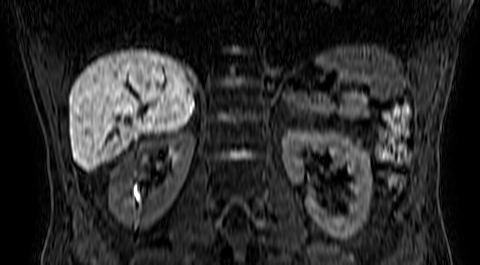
Liver MRI in the hepatobiliary phase after gadoxetic acid, coronal reformat.
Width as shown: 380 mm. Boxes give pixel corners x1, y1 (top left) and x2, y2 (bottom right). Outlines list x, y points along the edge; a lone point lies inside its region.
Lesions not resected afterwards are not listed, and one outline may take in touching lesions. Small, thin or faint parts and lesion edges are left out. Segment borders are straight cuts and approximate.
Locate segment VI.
x1=69 y1=96 x2=193 y2=171.
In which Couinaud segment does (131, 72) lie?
Segment VII.
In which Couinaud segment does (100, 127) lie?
Segment VI.
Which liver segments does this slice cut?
Segments VI and VII.